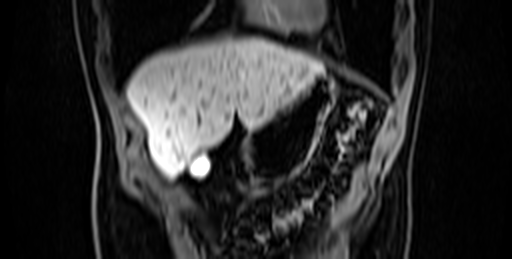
Liver MRI in the hepatobiliary phase after gadoxetic acid, coronal reformat.
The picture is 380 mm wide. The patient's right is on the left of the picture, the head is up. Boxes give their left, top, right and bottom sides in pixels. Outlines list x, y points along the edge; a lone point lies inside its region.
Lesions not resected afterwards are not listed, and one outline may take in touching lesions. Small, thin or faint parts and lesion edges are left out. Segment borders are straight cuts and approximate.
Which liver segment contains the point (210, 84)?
Segment IV.
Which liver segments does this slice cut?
Segments II, III, IV, V and VIII.
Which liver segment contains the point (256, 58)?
Segment II.